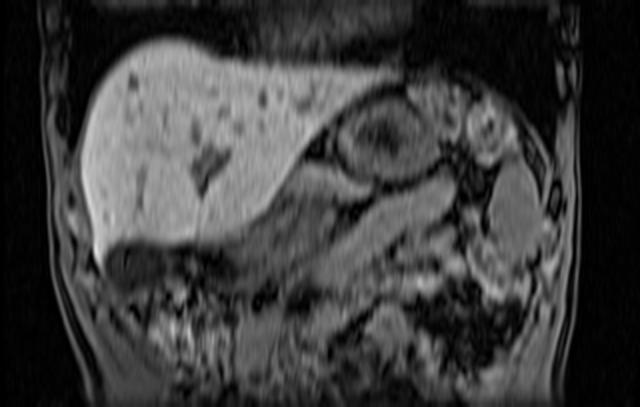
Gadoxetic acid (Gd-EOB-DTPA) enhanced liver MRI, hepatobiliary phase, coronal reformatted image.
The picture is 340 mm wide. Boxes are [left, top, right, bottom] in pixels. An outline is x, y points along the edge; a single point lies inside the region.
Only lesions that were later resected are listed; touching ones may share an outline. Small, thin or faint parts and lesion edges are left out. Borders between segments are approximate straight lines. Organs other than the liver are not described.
Segment II (left lateral section, superior) is seen at [230, 68, 399, 152]. Segment III (left lateral section, inferior) is seen at [202, 153, 297, 236]. Segment IV (left medial section) lies at outline 152,40 188,40 209,57 241,63 229,156 216,169 189,171 203,198 203,224 198,236 179,236 176,242 118,236 138,190 132,159 138,156 148,100 144,57. Segment V (right anterior section, inferior) is seen at [82, 169, 137, 270]. Segment VIII (right anterior section, superior) occupies [78, 45, 147, 169].
No lesion that was later resected is cut by this slice.